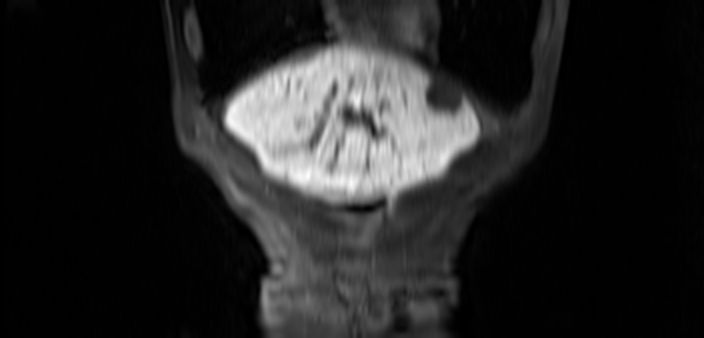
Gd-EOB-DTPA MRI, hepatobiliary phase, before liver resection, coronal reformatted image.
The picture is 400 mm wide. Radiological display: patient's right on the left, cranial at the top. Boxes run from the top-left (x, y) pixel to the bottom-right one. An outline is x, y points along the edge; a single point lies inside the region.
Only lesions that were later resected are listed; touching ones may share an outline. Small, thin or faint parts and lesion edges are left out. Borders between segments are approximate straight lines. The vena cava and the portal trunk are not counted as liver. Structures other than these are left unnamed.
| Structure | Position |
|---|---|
| liver | (224, 37) to (481, 194) |
| focal liver lesion | (424, 69) to (463, 115); in segment II, partly also segment III; longest diameter 31 mm here; hypointense to the surrounding liver |